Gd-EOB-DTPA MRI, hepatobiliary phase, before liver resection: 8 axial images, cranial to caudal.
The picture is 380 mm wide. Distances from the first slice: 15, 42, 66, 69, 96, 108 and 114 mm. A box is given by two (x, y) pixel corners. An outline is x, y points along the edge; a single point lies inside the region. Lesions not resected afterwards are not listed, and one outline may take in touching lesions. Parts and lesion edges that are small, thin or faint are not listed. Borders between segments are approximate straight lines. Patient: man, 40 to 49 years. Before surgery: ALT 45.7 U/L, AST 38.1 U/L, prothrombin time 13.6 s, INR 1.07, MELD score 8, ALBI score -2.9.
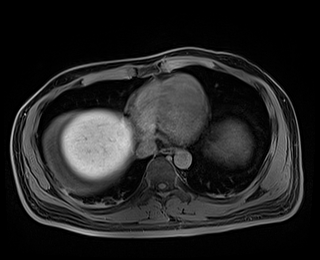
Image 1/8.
Cuts segments IV, VII and VIII.
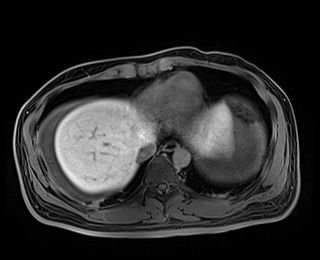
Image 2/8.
Cuts segments II, IV, VII and VIII.
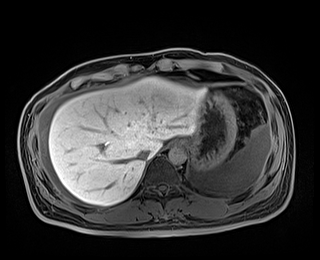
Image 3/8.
Cuts segments I, II, IV, VII and VIII.
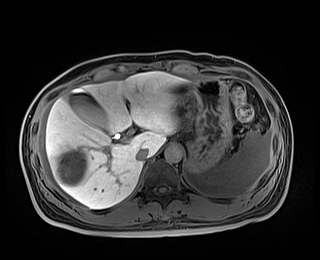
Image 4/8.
Cuts segments I, III, IV, V and VI. Hepatic lesion at (54, 148)-(89, 187), in segment VI, partly also segment V, longest diameter 49 mm here, hypointense to the surrounding liver.
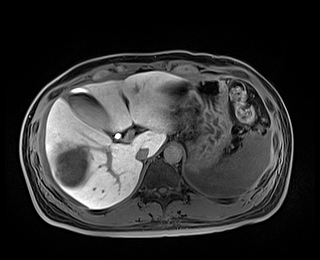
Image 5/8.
Cuts segments I, III, IV, V and VI. Hepatic lesion at (48, 138)-(94, 190), located in segments V and VI, 62 mm across on this slice, hypointense to the surrounding liver.
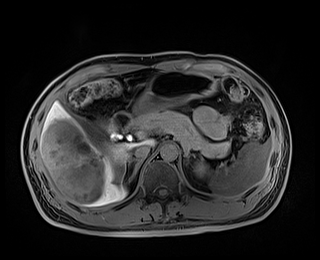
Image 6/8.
Cuts segments V and VI. Hepatic lesion at (41, 118)-(105, 204), located in segments V and VI, longest diameter 112 mm here, hypointense to the surrounding liver.
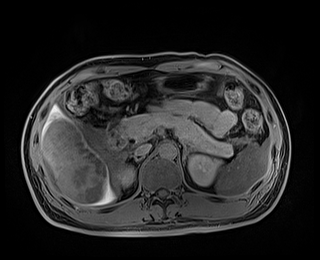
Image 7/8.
Cuts segments V and VI. Hepatic lesion at (42, 118)-(107, 204), in segments V and VI, measuring 112 mm on this slice, hypointense relative to the liver.
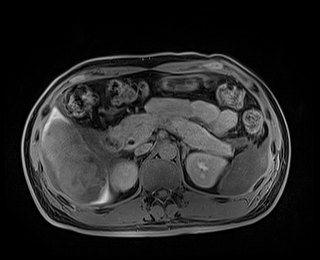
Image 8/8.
Cuts segments V and VI. Hepatic lesion at (42, 118)-(107, 203), in segments V and VI, measuring 113 mm on this slice, hypointense to the surrounding liver.
Summary: hepatic lesion in segments V and VI, up to 113 mm across; later resected. Histology of the resected specimen: hepatocellular carcinoma. Non-tumoral liver on pathology: fibrosis or cirrhosis.
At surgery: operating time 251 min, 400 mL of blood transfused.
Post-hepatectomy liver failure of grade B or C was recorded.